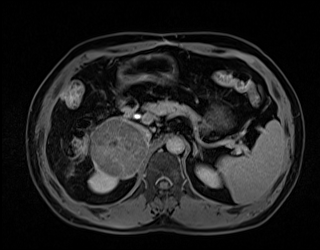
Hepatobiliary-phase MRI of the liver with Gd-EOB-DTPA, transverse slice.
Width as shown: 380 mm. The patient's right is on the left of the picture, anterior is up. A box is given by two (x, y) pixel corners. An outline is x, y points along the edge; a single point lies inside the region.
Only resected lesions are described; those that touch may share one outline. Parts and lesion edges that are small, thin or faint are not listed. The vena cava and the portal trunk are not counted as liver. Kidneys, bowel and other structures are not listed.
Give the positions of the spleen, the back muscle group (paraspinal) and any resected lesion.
Spleen: outline (273, 121) (278, 123) (282, 133) (282, 158) (279, 168) (270, 185) (259, 197) (247, 202) (235, 200) (224, 174) (220, 170) (220, 162) (226, 158) (238, 159) (251, 155) (259, 136) (266, 129) (267, 125). The right back muscle group (paraspinal) lies at outline (140, 194) (143, 195) (147, 204) (155, 198) (161, 200) (162, 202) (159, 211) (148, 222) (134, 226) (116, 226) (99, 216) (99, 214) (107, 212) (110, 208) (115, 208) (124, 203) (127, 203). Left back muscle group (paraspinal): outline (184, 195) (193, 200) (203, 201) (216, 210) (218, 214) (237, 215) (231, 221) (214, 227) (189, 227) (172, 216) (174, 207) (170, 212) (167, 208) (167, 202) (170, 198) (174, 197) (178, 201). Hepatic lesion: outline (114, 118) (120, 118) (123, 121) (126, 121) (139, 128) (145, 133) (148, 143) (147, 155) (144, 162) (134, 172) (124, 177) (116, 177) (104, 173) (98, 168) (91, 153) (91, 139) (94, 131) (101, 124), 72 mm across on this slice.